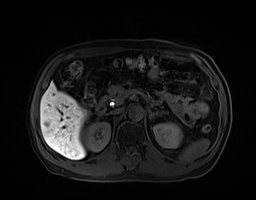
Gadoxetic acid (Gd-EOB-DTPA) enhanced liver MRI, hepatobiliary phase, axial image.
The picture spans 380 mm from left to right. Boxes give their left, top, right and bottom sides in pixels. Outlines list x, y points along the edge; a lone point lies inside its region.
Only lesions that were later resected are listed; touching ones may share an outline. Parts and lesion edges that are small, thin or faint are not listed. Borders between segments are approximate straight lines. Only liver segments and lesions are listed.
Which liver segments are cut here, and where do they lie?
Segment V (right anterior section, inferior) lies at left=40, top=82, right=85, bottom=130. Segment VI (right posterior section, inferior) lies at left=42, top=126, right=84, bottom=159. The lesion is seen at left=43, top=119, right=51, bottom=127, lying in segment V, longest diameter 13 mm here, hypointense relative to the liver.